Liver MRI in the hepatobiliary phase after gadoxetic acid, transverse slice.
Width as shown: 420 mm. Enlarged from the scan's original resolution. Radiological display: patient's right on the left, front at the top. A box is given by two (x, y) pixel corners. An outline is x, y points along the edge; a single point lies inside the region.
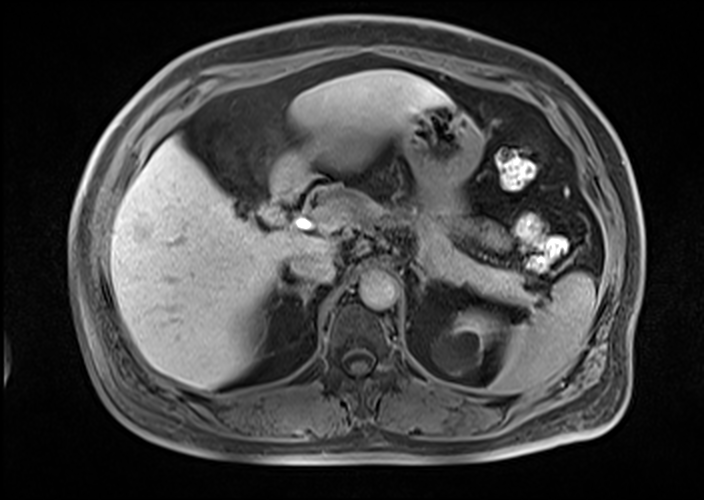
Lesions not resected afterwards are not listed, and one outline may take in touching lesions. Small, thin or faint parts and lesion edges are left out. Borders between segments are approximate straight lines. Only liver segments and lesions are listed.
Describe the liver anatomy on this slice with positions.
Segment 1 lies at (311, 246). Segment 3 is seen at outline (364, 70) (407, 70) (445, 92) (455, 102) (455, 107) (434, 107) (390, 127) (379, 139) (302, 129) (286, 113) (300, 92) (332, 78). Segment 5 occupies outline (172, 136) (181, 140) (187, 153) (199, 162) (213, 183) (227, 196) (238, 220) (251, 224) (262, 234) (281, 232) (293, 238) (297, 242) (297, 251) (281, 261) (248, 259) (112, 265) (116, 214) (128, 186) (148, 165) (156, 150). Segment 6: outline (248, 260) (279, 260) (279, 263) (267, 289) (243, 320) (247, 346) (245, 367) (211, 387) (196, 387) (156, 369) (142, 355) (124, 323) (112, 283) (112, 266).
This slice passes through no resected lesion.